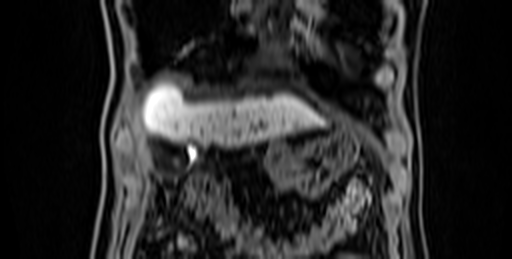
Gadoxetic acid (Gd-EOB-DTPA) enhanced liver MRI, hepatobiliary phase, coronal reformatted image.
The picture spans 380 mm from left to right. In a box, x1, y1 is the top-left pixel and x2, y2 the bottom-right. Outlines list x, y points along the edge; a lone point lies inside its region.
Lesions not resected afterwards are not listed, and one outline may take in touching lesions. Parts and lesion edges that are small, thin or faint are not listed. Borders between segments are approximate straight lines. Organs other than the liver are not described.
Segment II lies at x1=220 y1=93 x2=311 y2=108. Segment III lies at x1=214 y1=109 x2=327 y2=145. Segment IV: x1=142 y1=85 x2=223 y2=149.
This slice passes through no resected lesion.